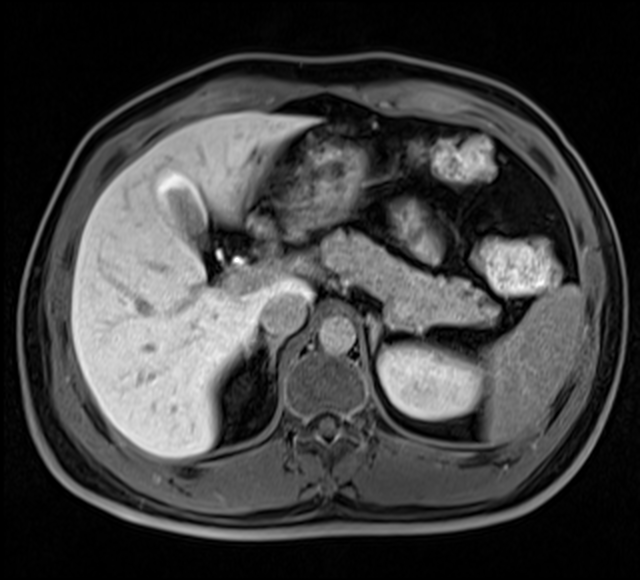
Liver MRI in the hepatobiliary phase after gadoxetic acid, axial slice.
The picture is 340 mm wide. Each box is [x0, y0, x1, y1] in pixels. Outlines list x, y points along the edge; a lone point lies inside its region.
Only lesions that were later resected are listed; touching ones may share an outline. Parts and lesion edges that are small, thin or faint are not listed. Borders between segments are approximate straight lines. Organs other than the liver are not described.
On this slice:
- Segment I (caudate lobe): outline 284,278 299,280 307,286 311,295 304,297 295,293 282,293 266,299 262,290
- Segment III (left lateral section, inferior): outline 242,112 307,116 313,118 313,123 294,131 271,147 254,147 236,117 236,114
- Segment IV (left medial section): outline 226,114 235,114 253,144 247,158 249,177 229,211 216,209 202,188 177,169 166,169 150,181 130,167 170,134
- Segment V (right anterior section, inferior): outline 128,168 151,182 153,193 169,210 173,227 199,258 208,288 230,296 261,290 267,301 257,319 72,313 74,272 86,222 102,192
- Segment VI (right posterior section, inferior): outline 74,312 206,320 255,318 251,339 221,366 211,382 213,439 207,449 183,457 158,455 136,445 110,421 88,385 78,359 72,331